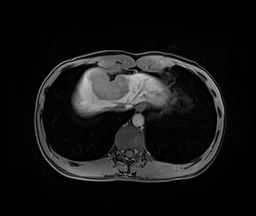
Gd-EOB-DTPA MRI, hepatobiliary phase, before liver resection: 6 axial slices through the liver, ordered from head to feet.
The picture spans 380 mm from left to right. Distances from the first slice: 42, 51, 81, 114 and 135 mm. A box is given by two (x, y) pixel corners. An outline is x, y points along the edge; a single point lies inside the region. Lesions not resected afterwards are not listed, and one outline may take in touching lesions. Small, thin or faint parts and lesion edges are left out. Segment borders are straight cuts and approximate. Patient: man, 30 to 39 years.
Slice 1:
Seen here: the liver. Hepatic lesion at (90, 70)-(128, 99), measuring 63 mm on this slice, hypointense to the surrounding liver.
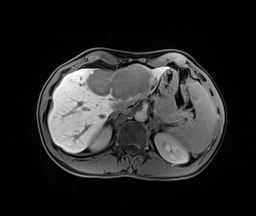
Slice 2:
Seen here: the liver. Hepatic lesion at (87, 64)-(150, 99), 96 mm across on this slice, darker than the surrounding parenchyma.
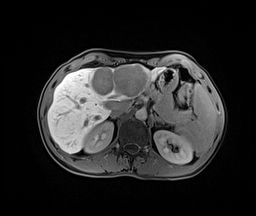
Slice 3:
Seen here: the liver. Hepatic lesion at (91, 65)-(147, 96), 86 mm across on this slice, darker than the surrounding parenchyma.
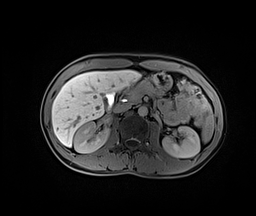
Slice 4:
Seen here: the liver.
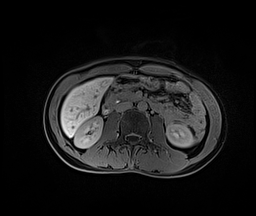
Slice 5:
Seen here: segments V and VI.
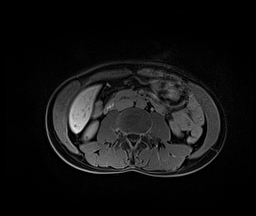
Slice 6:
Seen here: the liver.
Impression: hepatic lesion, up to 100 mm across; later resected. Histology of the resected specimen: malignant liver tumor, subtype not specified.